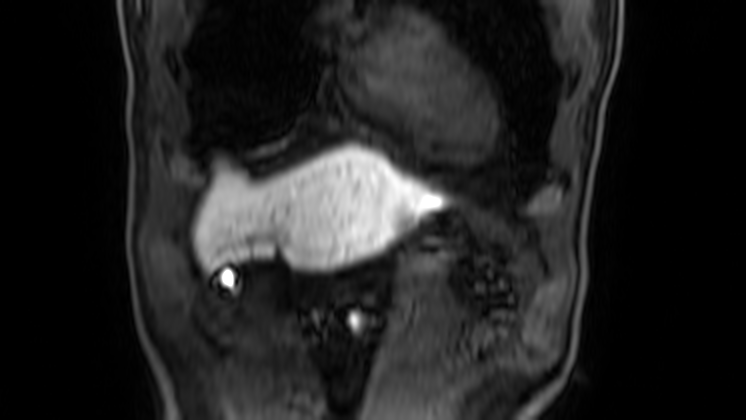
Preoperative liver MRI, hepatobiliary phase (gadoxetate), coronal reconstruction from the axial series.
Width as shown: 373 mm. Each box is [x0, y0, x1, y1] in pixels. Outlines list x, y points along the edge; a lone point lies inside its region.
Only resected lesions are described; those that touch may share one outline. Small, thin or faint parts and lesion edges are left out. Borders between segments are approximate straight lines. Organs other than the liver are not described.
Segment 2 is seen at outline 345,140 384,148 399,172 411,173 405,177 407,180 422,180 433,187 298,187 296,168 304,166 302,161 304,164 314,160 319,152 327,155. Segment 3 occupies outline 298,188 434,188 449,198 446,207 416,227 401,231 396,243 372,259 345,263 334,275 309,275 306,271 293,271 288,261 280,258 276,246 300,198. Segment 4: outline 211,164 244,164 235,176 286,176 289,168 295,168 299,198 281,234 269,245 272,259 237,259 207,271 208,265 198,258 200,217 210,194 202,181 212,178.